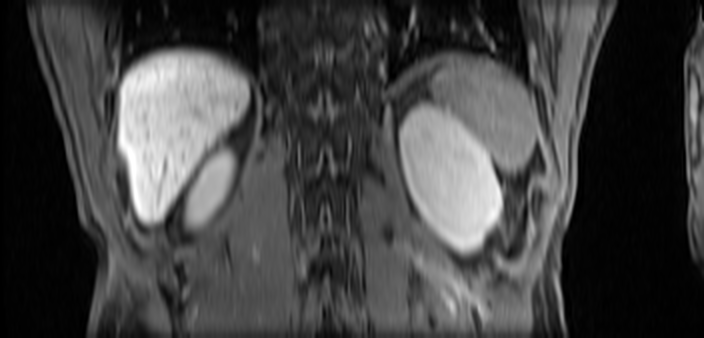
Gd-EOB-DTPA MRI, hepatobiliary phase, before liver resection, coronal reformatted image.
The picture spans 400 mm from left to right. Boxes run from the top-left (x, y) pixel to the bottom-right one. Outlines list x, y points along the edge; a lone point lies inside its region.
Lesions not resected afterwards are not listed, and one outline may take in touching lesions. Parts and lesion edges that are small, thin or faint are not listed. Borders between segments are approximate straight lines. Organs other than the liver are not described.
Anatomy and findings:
- Segment VI: (118, 142) to (209, 221)
- Segment VII: (118, 53) to (247, 142)